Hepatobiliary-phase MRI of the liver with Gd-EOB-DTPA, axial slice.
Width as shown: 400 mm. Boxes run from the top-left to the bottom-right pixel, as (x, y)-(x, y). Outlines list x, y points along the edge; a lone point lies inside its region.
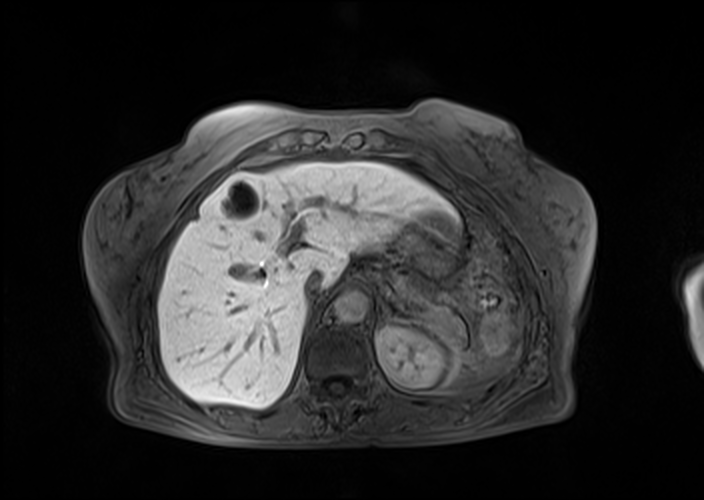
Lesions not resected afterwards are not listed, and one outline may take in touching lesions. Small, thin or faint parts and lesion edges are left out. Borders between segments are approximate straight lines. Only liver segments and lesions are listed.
{"segment I": "(332, 265)", "segment II": "(349, 203)", "segment IV": "(263, 200)", "segment VII": "(248, 356)", "segment VIII": "(219, 264)"}
No lesion that was later resected is cut by this slice.